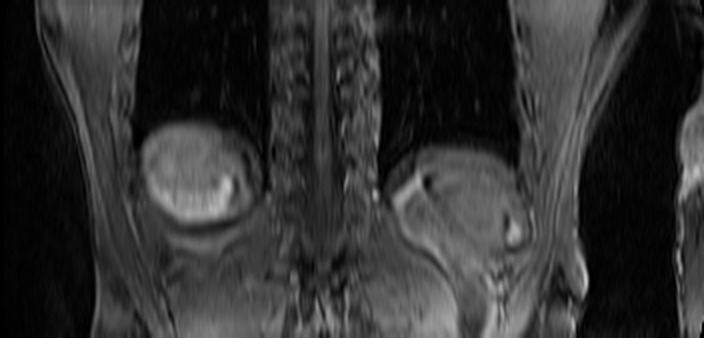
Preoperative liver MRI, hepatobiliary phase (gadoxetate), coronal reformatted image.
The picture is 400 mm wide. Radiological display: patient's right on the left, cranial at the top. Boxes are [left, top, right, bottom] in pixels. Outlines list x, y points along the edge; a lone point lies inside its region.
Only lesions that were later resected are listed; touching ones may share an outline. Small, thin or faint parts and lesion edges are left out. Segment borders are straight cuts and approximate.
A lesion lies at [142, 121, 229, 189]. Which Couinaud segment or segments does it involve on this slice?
S7.
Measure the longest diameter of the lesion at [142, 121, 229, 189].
About 52 mm.
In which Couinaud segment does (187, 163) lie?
S7.
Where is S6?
Outline 163,200 229,201 231,209 224,221 173,221 160,205 154,204.
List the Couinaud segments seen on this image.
S6 and S7.